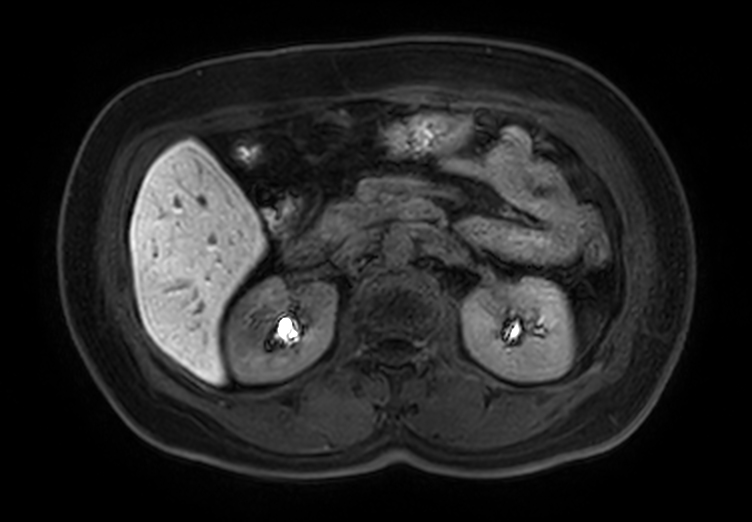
Gadoxetic acid (Gd-EOB-DTPA) enhanced liver MRI, hepatobiliary phase, axial image.
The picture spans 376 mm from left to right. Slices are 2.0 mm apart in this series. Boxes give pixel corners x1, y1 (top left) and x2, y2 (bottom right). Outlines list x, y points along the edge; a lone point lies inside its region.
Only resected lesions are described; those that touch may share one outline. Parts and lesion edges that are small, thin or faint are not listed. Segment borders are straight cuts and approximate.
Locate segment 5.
Outline 182,142 193,142 203,148 239,188 257,216 263,247 243,275 134,275 130,226 140,188 152,164.
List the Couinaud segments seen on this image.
Segments 5 and 6.
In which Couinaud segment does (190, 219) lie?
Segment 5.
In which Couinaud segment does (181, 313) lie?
Segment 6.